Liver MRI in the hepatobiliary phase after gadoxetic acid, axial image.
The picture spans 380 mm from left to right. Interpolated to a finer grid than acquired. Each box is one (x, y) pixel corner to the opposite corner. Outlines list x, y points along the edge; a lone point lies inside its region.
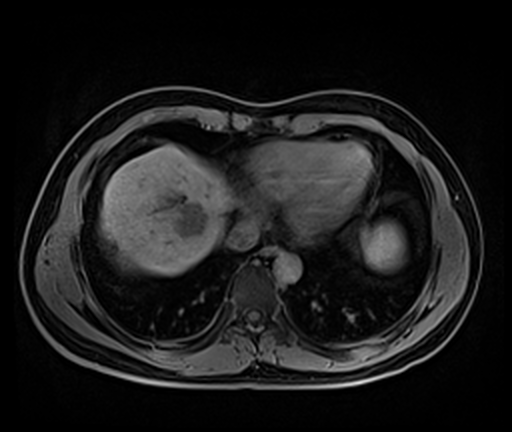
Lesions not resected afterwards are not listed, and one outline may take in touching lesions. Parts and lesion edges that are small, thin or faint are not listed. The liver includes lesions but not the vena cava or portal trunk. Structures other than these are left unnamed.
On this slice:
- Liver: outline 162,146 179,148 188,158 207,164 221,174 235,188 237,194 237,207 223,218 219,228 219,239 211,247 206,247 205,253 193,265 173,275 160,275 136,267 127,257 122,257 102,235 102,200 106,184 128,160 149,154 and outline 378,222 391,222 401,234 403,257 395,271 372,269 360,251 362,234
- Focal liver lesion: outline 164,188 175,188 185,194 188,202 201,204 207,214 207,225 203,235 178,235 172,225 174,212 164,211 158,205 158,194; measuring 46 mm on this slice; hypointense relative to the liver